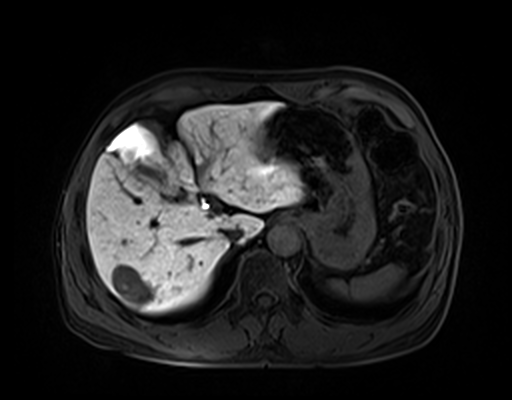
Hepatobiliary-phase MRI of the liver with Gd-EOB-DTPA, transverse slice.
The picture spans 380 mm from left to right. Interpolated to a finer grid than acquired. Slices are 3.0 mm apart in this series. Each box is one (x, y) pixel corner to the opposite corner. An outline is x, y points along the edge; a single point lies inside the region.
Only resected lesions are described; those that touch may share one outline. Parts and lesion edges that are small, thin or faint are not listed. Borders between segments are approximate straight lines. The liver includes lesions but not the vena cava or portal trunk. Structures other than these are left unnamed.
{"liver": "outline 252,102 281,104 261,122 261,161 291,166 301,197 254,213 263,227 253,237 220,227 227,249 195,301 165,311 124,301 98,273 86,227 100,156 115,158 172,204 191,200 210,220 247,212 204,187 206,168 182,137 180,118 204,106 and outline 172,144 179,144 187,156 191,179 195,186 195,191 191,195 185,187 170,193 162,185 162,164 170,159 168,152", "spleen": "outline 390,264 395,264 401,270 401,277 391,289 381,295 354,297 339,289 332,289 328,285 330,278 339,278 342,282 347,282 351,286 354,276 358,278 371,276 376,272 381,272", "focal liver lesion": "outline 118,264 131,266 142,280 147,280 153,284 155,297 151,303 138,305 116,293 112,283 112,270; located in segment 7; longest diameter 39 mm here; hypointense relative to the liver"}